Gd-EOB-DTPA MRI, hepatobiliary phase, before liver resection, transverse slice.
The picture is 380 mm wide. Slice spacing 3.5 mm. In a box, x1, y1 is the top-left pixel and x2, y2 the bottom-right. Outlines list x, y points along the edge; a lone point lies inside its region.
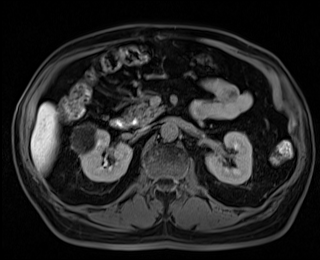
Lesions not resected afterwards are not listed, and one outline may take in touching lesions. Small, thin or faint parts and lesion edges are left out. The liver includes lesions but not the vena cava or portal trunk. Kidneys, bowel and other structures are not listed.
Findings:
- Liver: outline 46,102 51,103 55,109 59,124 59,133 58,151 53,160 52,166 46,174 43,174 39,172 33,164 30,152 30,139 38,119 39,110
- Right paraspinal muscle group (erector spinae): outline 136,195 143,196 147,206 149,206 150,201 156,197 162,203 162,211 151,226 115,227 104,224 94,217 97,212 106,211 114,205 116,205 115,211 119,213 122,207 130,203
- Left paraspinal muscle group (erector spinae): outline 194,197 199,198 210,206 218,206 224,211 236,215 238,220 225,227 221,226 206,230 196,230 193,229 192,226 179,226 167,211 167,207 177,198 181,198 184,202